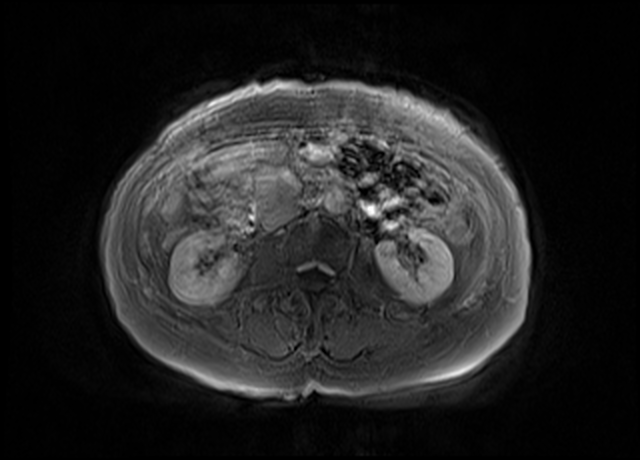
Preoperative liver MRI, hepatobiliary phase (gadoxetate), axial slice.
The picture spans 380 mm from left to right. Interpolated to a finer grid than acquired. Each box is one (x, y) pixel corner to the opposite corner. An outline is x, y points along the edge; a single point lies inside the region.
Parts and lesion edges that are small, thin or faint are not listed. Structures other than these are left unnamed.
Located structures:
- Right paraspinal musculature: (277, 337)
- Left paraspinal musculature: (344, 339)